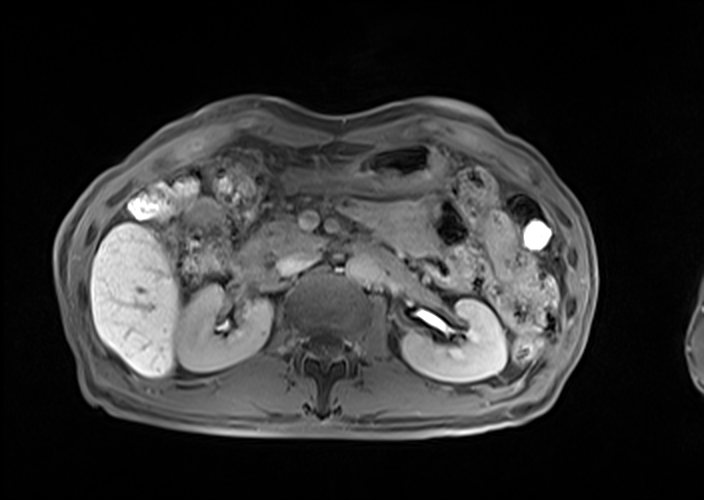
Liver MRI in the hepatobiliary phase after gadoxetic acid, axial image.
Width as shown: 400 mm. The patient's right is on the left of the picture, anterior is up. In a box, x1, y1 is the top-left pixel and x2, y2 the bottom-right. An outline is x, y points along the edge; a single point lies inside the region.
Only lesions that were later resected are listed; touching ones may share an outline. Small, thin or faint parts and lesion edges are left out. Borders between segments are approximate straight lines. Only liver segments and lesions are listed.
{"segment V": "(130, 255)", "segment VI": "(139, 323)"}
No resected lesion lies on this slice.